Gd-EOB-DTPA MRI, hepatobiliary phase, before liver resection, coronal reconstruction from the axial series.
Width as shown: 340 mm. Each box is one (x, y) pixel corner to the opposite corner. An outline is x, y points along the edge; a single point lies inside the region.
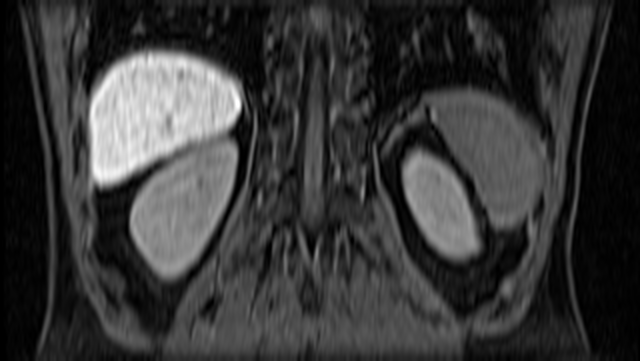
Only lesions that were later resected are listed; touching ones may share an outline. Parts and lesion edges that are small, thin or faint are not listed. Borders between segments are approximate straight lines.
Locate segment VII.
Outline 149,51 196,56 199,62 224,73 227,79 233,80 239,111 90,112 110,69 117,62 124,62 127,56 146,56.
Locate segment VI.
Outline 90,113 237,113 237,117 224,134 211,134 208,140 189,140 186,146 175,146 166,157 155,157 144,168 135,168 127,179 119,179 116,185 99,185 92,173.
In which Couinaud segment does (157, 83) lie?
Segment VII.
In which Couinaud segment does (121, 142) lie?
Segment VI.
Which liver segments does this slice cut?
Segments VI and VII.